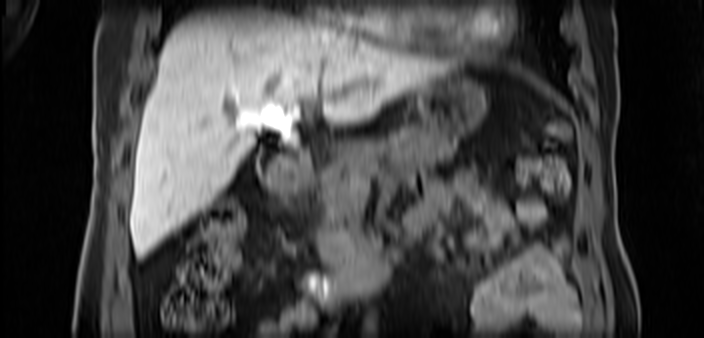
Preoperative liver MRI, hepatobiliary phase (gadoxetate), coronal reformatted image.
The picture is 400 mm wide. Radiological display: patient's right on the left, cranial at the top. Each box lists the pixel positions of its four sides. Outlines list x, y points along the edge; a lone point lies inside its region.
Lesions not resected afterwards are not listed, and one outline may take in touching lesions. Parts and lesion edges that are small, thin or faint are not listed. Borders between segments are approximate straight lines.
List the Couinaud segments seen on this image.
Segments II, III, IV, V and VIII.
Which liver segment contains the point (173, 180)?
Segment V.
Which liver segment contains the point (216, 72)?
Segment VIII.
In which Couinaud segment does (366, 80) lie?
Segment II.